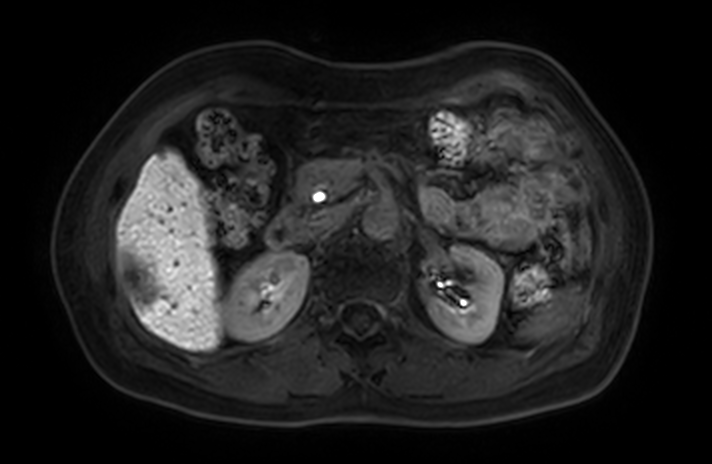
Liver MRI in the hepatobiliary phase after gadoxetic acid, axial slice.
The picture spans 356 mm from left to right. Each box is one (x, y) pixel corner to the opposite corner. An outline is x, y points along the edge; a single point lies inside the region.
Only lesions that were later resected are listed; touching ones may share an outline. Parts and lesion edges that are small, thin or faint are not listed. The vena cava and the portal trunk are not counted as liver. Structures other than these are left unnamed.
{"liver": "(116, 154) to (217, 349)", "spleen": "outline 568,286 573,286 577,290 577,305 571,317 547,335 524,337 520,333 520,328 528,320 535,318 536,314 541,314 542,308 547,306 548,302 553,302 556,296 563,294", "right paraspinal muscle group (erector spinae)": "(206, 338) to (355, 399)", "left paraspinal muscle group (erector spinae)": "(376, 338) to (525, 395)", "hepatic lesion": "(122, 248) to (157, 305); 31 mm across on this slice; hypointense to the surrounding liver"}